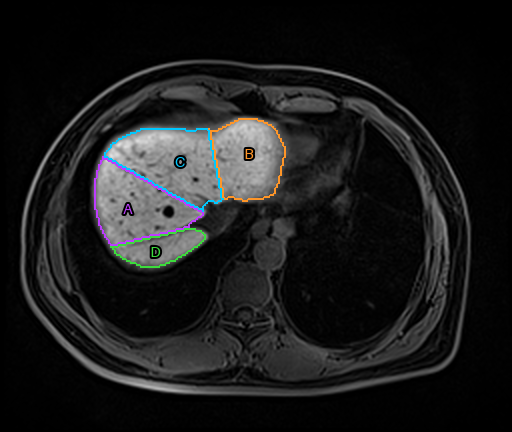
Preoperative liver MRI, hepatobiliary phase (gadoxetate), axial image, with regions outlined and lettered.
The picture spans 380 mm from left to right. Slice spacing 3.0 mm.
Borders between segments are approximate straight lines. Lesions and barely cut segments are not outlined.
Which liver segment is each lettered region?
A: segment 8
B: segment 2
C: segment 4
D: segment 7